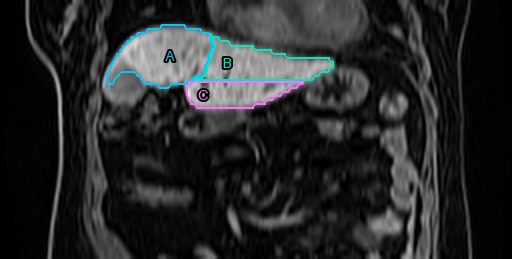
Preoperative liver MRI, hepatobiliary phase (gadoxetate), coronal reformat, with lettered outlines.
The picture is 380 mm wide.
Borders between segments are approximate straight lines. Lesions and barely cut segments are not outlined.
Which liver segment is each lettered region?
A: segment IV
B: segment II
C: segment III